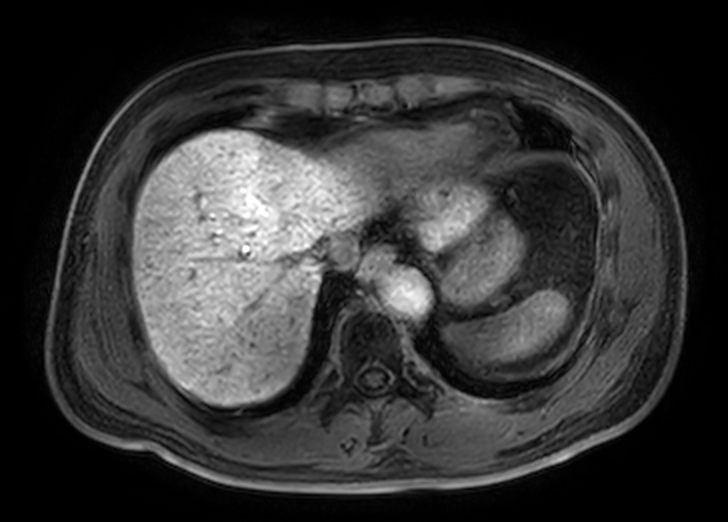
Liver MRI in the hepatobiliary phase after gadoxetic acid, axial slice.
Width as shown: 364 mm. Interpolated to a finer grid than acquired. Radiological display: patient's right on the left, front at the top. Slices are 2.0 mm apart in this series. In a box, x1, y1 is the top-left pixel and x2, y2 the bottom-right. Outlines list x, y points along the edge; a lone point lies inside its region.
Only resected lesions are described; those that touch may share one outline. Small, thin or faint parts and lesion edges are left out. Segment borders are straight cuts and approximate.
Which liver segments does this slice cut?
Couinaud segments II, IV, VII and VIII.
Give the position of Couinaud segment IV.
Outline 230,130 249,132 297,152 323,228 317,237 172,155 194,138.
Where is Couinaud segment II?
Outline 298,152 318,164 341,164 361,180 371,196 367,213 351,225 332,223 324,229 and outline 458,186 477,190 483,196 483,209 461,235 439,247 428,247 418,231 422,208 430,196 447,194.
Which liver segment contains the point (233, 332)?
Couinaud segment VII.